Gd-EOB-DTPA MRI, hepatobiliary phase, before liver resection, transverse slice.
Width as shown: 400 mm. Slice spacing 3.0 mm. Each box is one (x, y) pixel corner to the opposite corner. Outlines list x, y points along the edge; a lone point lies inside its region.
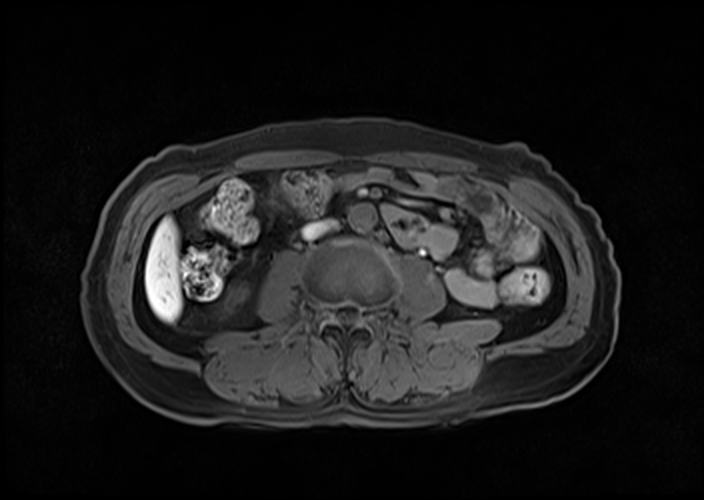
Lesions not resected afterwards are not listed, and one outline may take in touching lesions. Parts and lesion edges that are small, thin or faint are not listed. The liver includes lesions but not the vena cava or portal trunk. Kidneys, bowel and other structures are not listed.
The liver lies at outline 164,216 171,216 179,226 181,313 175,321 160,319 154,313 146,291 146,256 152,247 154,230. The right paraspinal muscle group lies at outline 292,330 307,340 308,350 319,340 335,358 337,371 315,395 294,397 274,391 265,403 240,403 220,395 206,381 208,366 218,356 271,350. The left paraspinal muscle group is seen at outline 390,342 407,342 412,346 457,342 462,348 471,348 475,356 475,373 469,381 437,391 410,389 403,397 370,399 367,391 360,391 354,385 354,352 373,348 380,358 385,358.